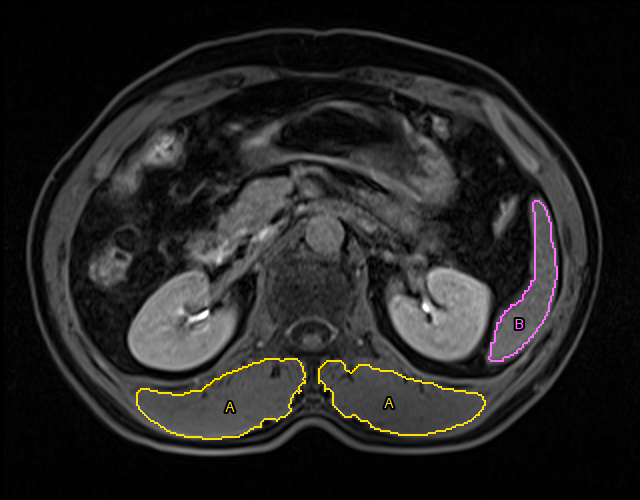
Liver MRI in the hepatobiliary phase after gadoxetic acid, transverse slice, with regions outlined and lettered.
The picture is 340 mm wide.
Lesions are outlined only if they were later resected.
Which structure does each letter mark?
A: paraspinal muscle group (erector spinae)
B: spleen